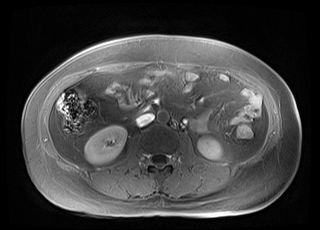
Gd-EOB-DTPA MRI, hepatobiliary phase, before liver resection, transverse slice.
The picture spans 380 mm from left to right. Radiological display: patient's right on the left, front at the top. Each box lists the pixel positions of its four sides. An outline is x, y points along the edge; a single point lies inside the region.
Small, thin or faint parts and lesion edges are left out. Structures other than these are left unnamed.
The right paraspinal musculature occupies outline (122, 165) (127, 166) (125, 174) (131, 174) (134, 168) (138, 168) (141, 175) (155, 180) (153, 192) (145, 197) (133, 196) (130, 193) (122, 198) (109, 194) (93, 181) (94, 172) (110, 172). The left paraspinal musculature lies at outline (197, 164) (207, 167) (219, 164) (227, 167) (229, 174) (226, 181) (219, 187) (203, 194) (184, 195) (179, 197) (171, 196) (165, 190) (165, 183) (168, 176) (173, 173) (180, 172) (184, 168) (187, 168) (192, 172) (193, 168).